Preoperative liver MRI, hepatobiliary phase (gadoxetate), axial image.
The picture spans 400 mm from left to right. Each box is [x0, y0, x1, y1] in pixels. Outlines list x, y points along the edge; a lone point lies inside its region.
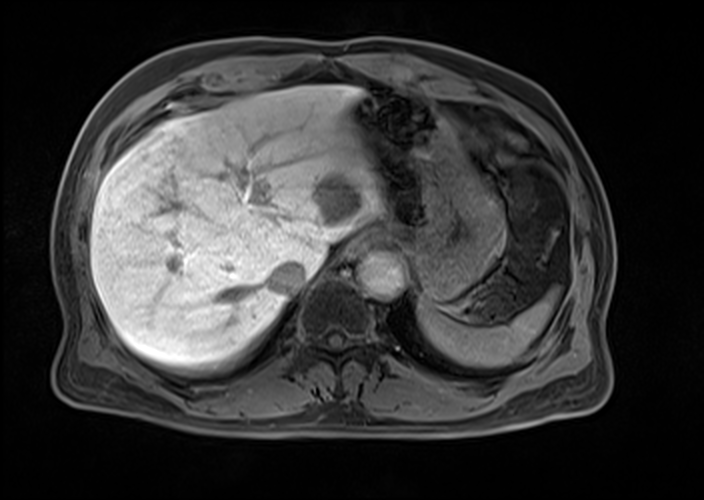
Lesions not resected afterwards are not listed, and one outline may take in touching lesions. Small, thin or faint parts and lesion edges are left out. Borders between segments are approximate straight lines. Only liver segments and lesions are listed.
{"S1": "(310, 255)", "S2": "(314, 175)", "S4": "(196, 160)", "S7": "(207, 333)", "S8": "(146, 251)", "liver lesion": "[312, 174, 361, 225]; lying in S2; 30 mm across on this slice; darker than the surrounding parenchyma"}